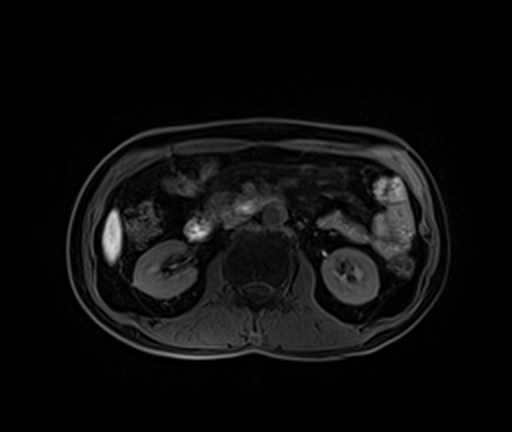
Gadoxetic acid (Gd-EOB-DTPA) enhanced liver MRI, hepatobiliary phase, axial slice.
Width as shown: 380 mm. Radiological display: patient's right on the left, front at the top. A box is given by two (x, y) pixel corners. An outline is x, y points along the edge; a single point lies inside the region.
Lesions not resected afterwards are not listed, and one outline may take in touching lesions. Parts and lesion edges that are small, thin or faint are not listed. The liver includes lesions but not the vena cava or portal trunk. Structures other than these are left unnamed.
The liver occupies (104, 212)-(119, 259). The right paraspinal muscle group occupies (156, 304)-(245, 345). The left paraspinal muscle group occupies (260, 302)-(359, 347).
No lesion that was later resected is cut by this slice.